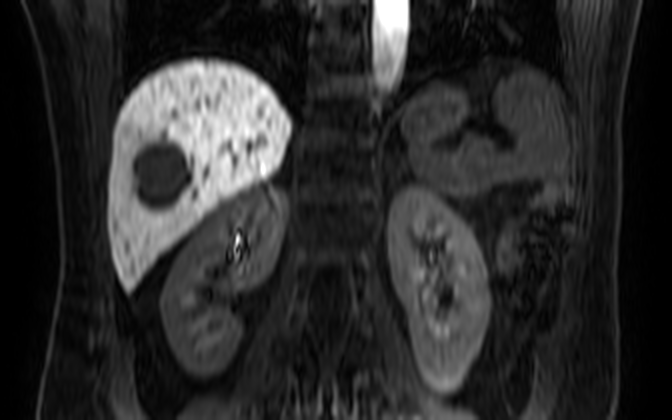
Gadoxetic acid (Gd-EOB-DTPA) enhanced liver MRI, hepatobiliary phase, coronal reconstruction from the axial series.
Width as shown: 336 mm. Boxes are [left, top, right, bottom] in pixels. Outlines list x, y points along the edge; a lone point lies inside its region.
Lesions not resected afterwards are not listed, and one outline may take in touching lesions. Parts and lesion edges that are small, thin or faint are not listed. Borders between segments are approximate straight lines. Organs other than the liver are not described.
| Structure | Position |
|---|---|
| S6 | outline 114,148 283,148 283,154 270,175 211,207 161,251 127,291 114,262 110,238 106,181 |
| S7 | outline 185,60 236,64 266,84 291,125 285,146 118,147 116,140 124,138 116,135 118,124 126,124 140,106 128,103 130,97 151,76 |
| liver lesion | outline 147,140 176,140 185,153 185,162 195,165 191,169 193,182 183,189 176,203 163,207 158,215 153,215 136,198 134,161; lying in S6; longest diameter 39 mm here; hypointense relative to the liver |